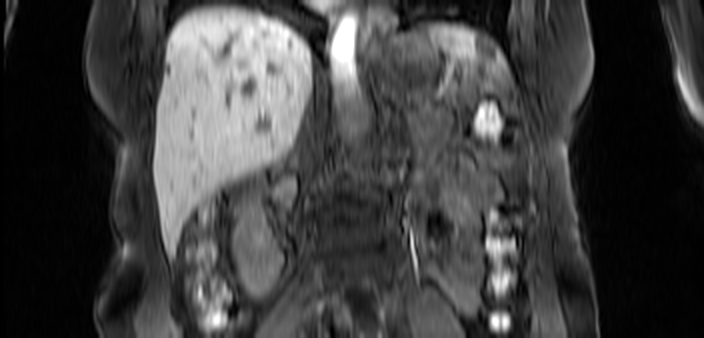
Preoperative liver MRI, hepatobiliary phase (gadoxetate), coronal reconstruction from the axial series.
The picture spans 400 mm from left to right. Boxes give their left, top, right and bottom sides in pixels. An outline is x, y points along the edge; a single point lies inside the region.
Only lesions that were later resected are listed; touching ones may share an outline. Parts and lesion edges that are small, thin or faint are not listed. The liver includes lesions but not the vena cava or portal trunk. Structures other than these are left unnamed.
Located structures:
- Liver: outline (207, 5) (255, 11) (267, 21) (280, 21) (306, 42) (311, 59) (309, 98) (289, 151) (250, 179) (219, 184) (208, 200) (201, 200) (197, 209) (189, 212) (189, 220) (181, 223) (175, 257) (169, 258) (152, 172) (164, 59) (172, 27) (188, 11) (204, 11)
No lesion that was later resected is cut by this slice.